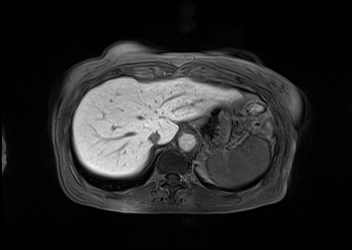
Gd-EOB-DTPA MRI, hepatobiliary phase, before liver resection, axial slice.
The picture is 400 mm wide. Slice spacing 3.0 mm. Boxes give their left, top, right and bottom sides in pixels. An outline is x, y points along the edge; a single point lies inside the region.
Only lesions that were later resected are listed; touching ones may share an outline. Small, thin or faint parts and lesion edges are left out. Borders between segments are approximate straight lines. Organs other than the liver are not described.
Segment I occupies outline (161, 119) (167, 119) (178, 126) (178, 130) (174, 137) (164, 144) (159, 144) (157, 142) (160, 135) (157, 132) (154, 132) (154, 126). Segment II occupies outline (177, 79) (188, 79) (217, 88) (232, 89) (236, 91) (238, 97) (232, 102) (216, 105) (206, 113) (184, 120) (175, 122) (167, 118) (161, 118) (158, 120) (163, 82). Segment IV: outline (121, 78) (129, 78) (130, 80) (139, 82) (162, 81) (158, 117) (153, 126) (153, 129) (108, 81). Segment VII lies at outline (74, 133) (149, 135) (147, 138) (150, 141) (151, 146) (146, 161) (137, 171) (123, 175) (104, 174) (90, 169) (81, 160) (77, 151). Segment VIII lies at outline (107, 81) (149, 125) (153, 130) (153, 133) (73, 132) (73, 117) (82, 99) (90, 90).
No lesion that was later resected is cut by this slice.